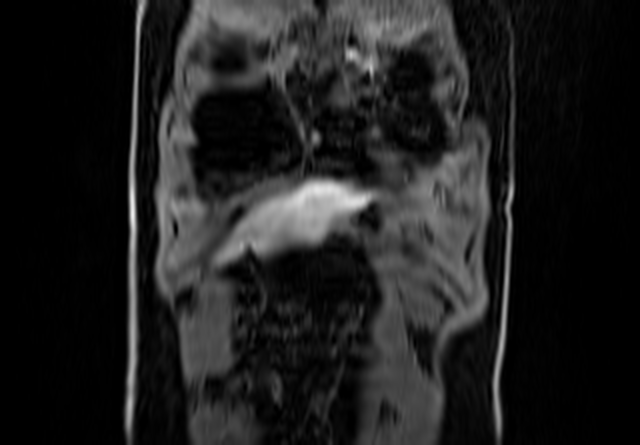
Gadoxetic acid (Gd-EOB-DTPA) enhanced liver MRI, hepatobiliary phase, coronal reformatted image.
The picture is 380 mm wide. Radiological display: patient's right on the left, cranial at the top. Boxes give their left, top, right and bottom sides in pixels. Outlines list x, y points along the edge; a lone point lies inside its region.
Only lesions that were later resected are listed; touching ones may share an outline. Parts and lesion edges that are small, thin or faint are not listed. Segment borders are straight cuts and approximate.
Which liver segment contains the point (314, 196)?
S2.
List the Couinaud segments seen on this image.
S2, S3 and S4.